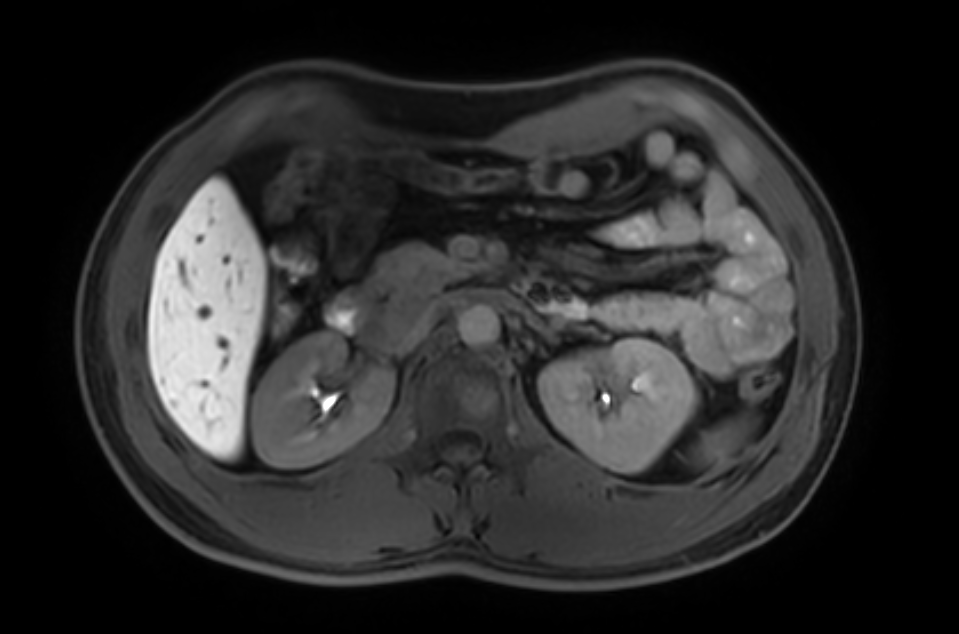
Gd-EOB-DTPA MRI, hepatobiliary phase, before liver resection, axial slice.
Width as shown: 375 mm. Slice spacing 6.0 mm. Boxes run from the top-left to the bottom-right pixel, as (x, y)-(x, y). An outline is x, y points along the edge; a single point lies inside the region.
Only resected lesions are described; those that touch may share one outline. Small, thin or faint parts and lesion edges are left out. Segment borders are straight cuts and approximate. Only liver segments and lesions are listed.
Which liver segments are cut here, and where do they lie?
Segment V: outline (210, 180) (223, 180) (232, 189) (262, 248) (264, 305) (250, 366) (248, 371) (151, 366) (148, 310) (157, 255) (189, 200). Segment VI is seen at outline (151, 367) (248, 372) (239, 451) (219, 458) (201, 449) (171, 417).
No lesion that was later resected is cut by this slice.